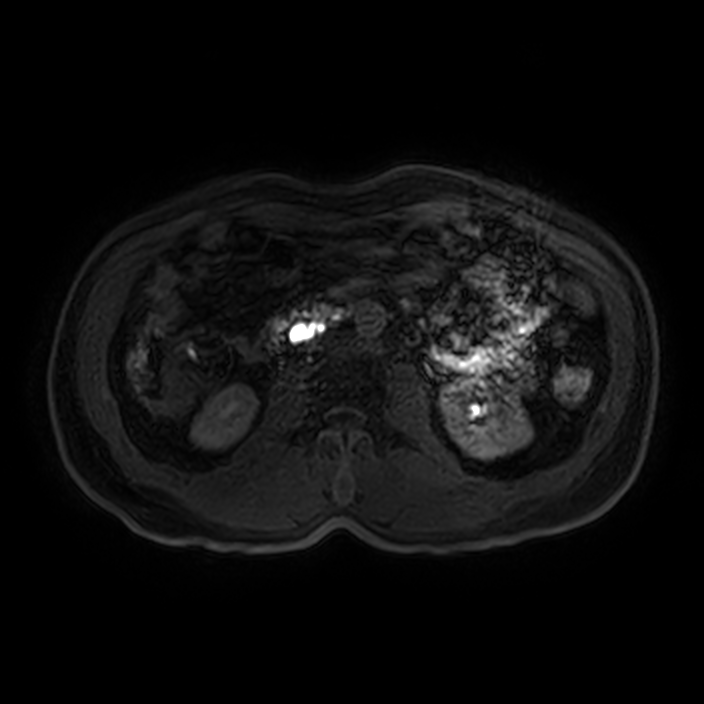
Gd-EOB-DTPA MRI, hepatobiliary phase, before liver resection, axial image.
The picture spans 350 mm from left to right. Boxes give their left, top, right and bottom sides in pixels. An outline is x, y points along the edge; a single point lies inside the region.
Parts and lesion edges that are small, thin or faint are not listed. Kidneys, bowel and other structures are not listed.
The right back muscle group (paraspinal) is seen at outline (298, 446) (312, 454) (320, 450) (331, 452) (341, 464) (337, 483) (327, 488) (331, 496) (327, 507) (313, 517) (277, 527) (244, 525) (208, 511) (198, 501) (198, 484) (255, 468) (268, 456). The left back muscle group (paraspinal) lies at outline (404, 446) (425, 452) (448, 470) (503, 486) (503, 503) (487, 517) (437, 533) (398, 533) (380, 527) (362, 513) (362, 504) (368, 503) (368, 492) (360, 481) (358, 466) (370, 452) (385, 454) (389, 466) (392, 450).